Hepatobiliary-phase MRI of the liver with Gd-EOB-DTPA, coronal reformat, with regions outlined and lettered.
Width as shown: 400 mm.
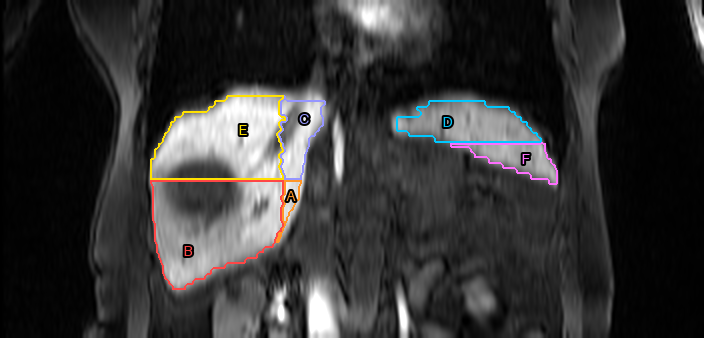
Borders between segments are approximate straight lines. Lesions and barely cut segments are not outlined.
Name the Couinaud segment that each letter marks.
A: segment V
B: segment VI
C: segment VIII
D: segment II
E: segment VII
F: segment III